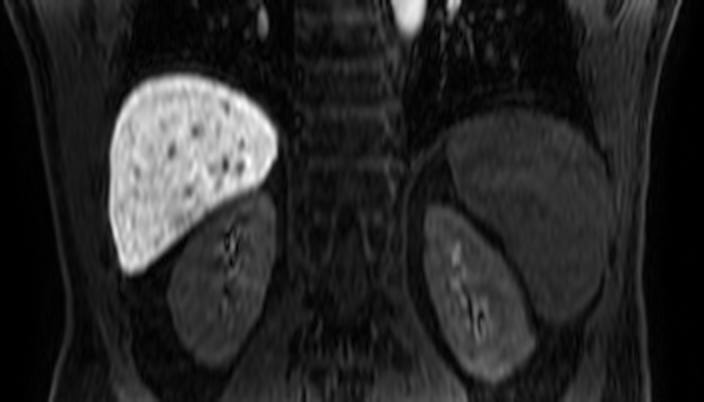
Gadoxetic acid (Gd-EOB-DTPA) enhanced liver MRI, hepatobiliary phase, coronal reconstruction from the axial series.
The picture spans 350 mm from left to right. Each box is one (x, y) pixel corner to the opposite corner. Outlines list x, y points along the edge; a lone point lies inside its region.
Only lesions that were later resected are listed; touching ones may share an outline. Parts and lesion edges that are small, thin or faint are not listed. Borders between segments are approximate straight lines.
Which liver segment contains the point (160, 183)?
Segment 6.
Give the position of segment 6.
Outline 115,132 274,132 275,155 263,179 248,192 239,192 236,204 215,204 145,268 126,272 120,264 110,219 110,149.
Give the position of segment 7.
Outline 157,76 202,76 204,80 214,80 251,101 273,131 117,132 118,117 128,97.
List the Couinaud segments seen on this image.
Segments 6 and 7.
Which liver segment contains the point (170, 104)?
Segment 7.